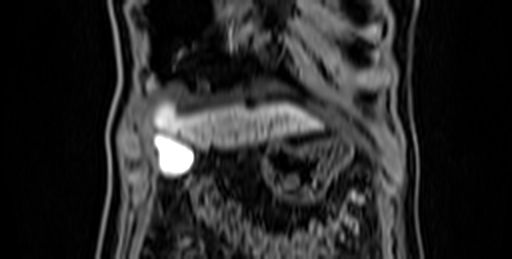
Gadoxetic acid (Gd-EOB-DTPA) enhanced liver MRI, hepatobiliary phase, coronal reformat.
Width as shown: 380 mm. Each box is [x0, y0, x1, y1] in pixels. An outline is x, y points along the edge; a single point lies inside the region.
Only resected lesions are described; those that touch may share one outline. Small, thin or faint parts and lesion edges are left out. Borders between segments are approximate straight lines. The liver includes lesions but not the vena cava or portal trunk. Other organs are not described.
Located structures:
- Liver: outline 279,101 292,101 294,109 312,113 323,122 321,128 316,133 288,133 284,141 236,145 234,149 219,149 213,141 210,149 154,144 158,138 150,122 156,120 152,114 157,105 169,102 176,117 185,117 210,110 219,113 237,105 255,109
No lesion that was later resected is cut by this slice.